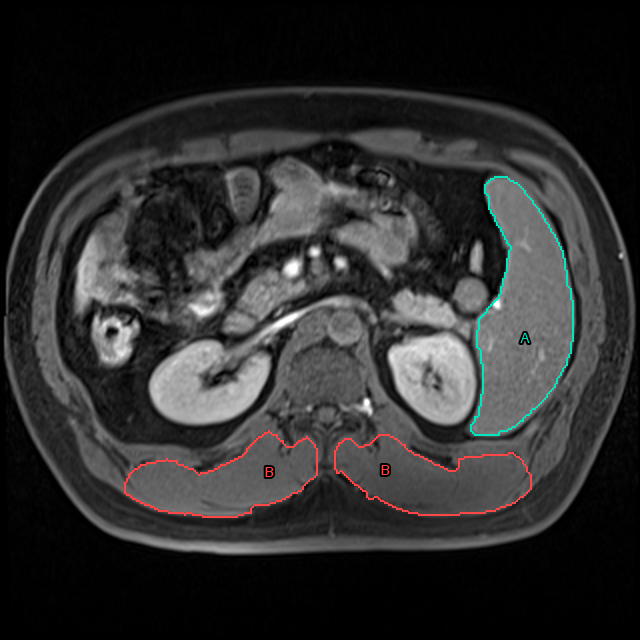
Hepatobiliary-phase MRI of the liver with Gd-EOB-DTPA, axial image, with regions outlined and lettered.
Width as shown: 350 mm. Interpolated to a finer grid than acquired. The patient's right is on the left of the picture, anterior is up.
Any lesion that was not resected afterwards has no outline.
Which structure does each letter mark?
A: spleen
B: paraspinal muscle group